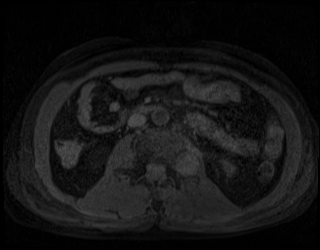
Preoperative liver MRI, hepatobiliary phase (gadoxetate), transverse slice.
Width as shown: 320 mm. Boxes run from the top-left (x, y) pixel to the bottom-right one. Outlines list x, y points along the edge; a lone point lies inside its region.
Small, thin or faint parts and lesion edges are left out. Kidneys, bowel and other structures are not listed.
{"right paraspinal muscle group": "(80, 184) to (150, 215)", "left paraspinal muscle group": "(186, 204)"}